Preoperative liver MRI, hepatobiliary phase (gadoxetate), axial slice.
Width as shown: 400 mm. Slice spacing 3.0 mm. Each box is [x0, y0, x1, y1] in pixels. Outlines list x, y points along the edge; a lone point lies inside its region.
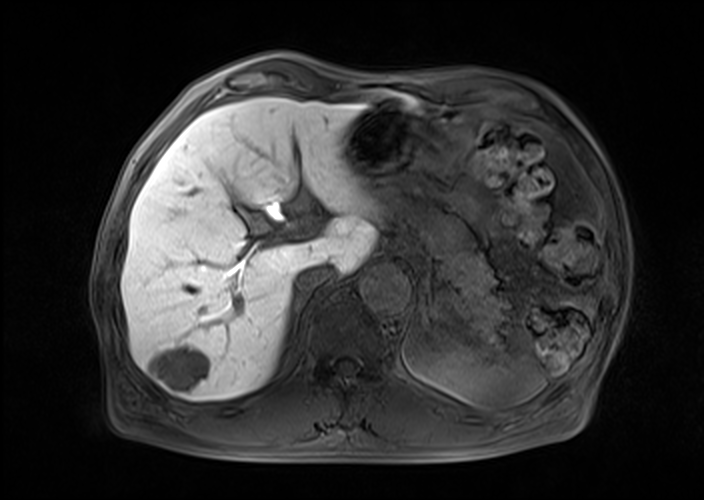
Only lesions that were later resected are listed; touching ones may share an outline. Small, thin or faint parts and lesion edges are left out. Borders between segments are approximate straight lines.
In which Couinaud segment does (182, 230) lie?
Segment 5.
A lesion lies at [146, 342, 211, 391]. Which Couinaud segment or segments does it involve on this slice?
Segment 6.
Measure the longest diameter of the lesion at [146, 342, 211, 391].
About 38 mm.
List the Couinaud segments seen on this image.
Segments 1, 3, 4, 5 and 6.
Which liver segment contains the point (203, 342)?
Segment 6.
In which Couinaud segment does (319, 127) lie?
Segment 3.
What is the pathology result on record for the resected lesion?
Hepatic metastasis.